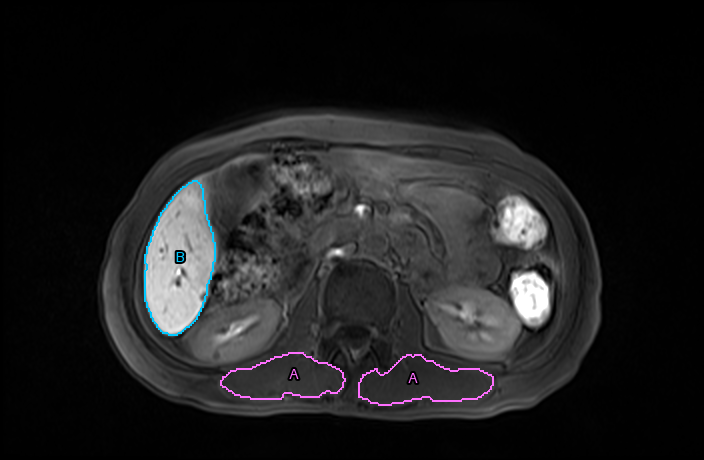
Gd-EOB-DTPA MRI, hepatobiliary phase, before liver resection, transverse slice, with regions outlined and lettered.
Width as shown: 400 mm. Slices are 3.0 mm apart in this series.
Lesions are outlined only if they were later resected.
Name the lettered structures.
A: paraspinal musculature
B: liver